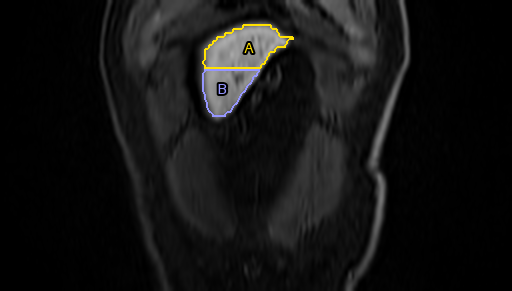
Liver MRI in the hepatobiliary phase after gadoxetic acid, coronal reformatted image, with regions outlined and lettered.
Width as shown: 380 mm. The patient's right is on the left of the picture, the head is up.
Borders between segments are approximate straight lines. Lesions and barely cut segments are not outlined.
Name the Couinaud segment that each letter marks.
A: S2
B: S3